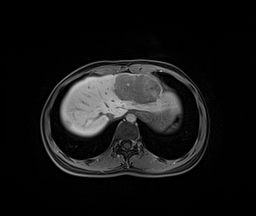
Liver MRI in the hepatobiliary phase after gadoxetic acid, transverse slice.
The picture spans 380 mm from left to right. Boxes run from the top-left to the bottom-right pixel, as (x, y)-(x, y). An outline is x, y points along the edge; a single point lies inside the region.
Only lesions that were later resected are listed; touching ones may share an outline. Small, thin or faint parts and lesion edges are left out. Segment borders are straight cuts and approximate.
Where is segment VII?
Outline (94, 114) (105, 114) (107, 117) (107, 121) (99, 131) (91, 135) (82, 135) (70, 130) (65, 126) (62, 120) (62, 116).
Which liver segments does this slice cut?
Segments I, II, IV, VII and VIII.
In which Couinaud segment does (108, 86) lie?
Segment IV.
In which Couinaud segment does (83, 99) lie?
Segment VIII.
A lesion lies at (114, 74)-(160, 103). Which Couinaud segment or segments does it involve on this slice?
Segment II.
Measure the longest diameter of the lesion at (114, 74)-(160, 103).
About 72 mm.
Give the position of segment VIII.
Outline (86, 78) (88, 78) (92, 83) (108, 108) (109, 112) (77, 115) (61, 115) (61, 105) (67, 93) (76, 83).